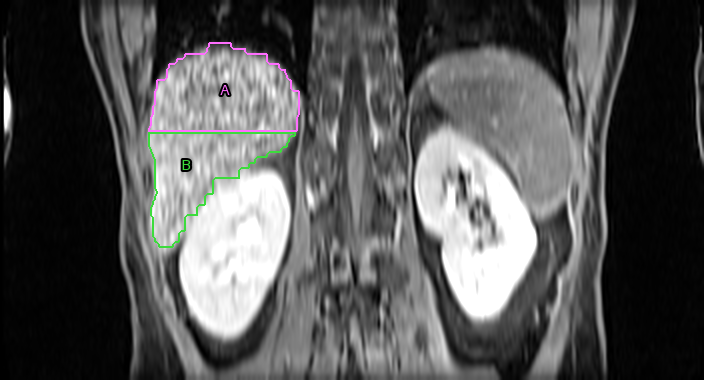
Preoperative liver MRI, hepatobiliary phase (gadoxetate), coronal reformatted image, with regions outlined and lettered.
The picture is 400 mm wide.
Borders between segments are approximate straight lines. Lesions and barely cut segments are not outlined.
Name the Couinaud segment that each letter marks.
A: segment VII
B: segment VI